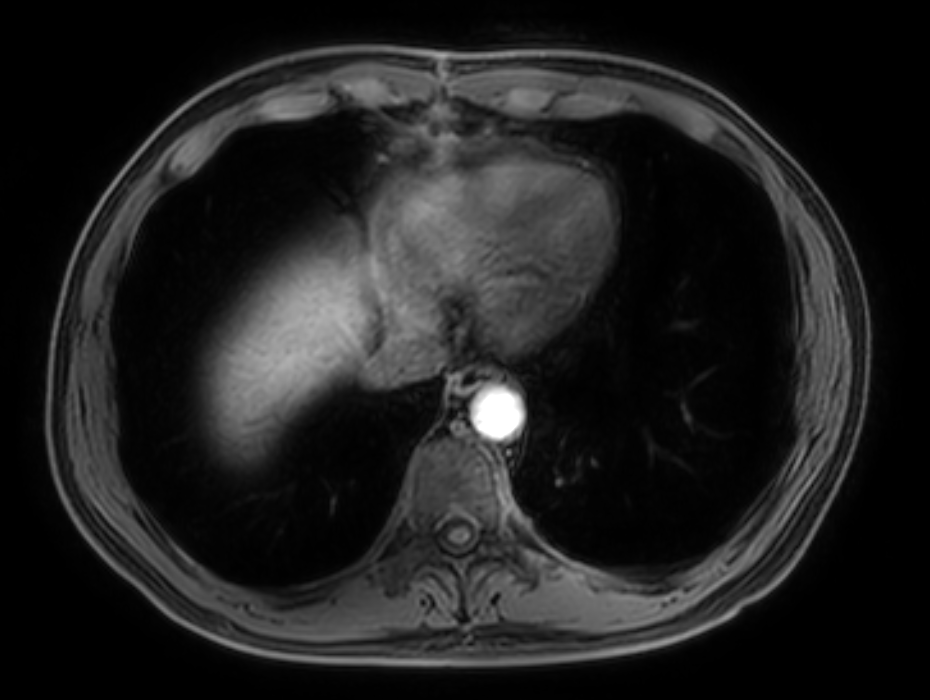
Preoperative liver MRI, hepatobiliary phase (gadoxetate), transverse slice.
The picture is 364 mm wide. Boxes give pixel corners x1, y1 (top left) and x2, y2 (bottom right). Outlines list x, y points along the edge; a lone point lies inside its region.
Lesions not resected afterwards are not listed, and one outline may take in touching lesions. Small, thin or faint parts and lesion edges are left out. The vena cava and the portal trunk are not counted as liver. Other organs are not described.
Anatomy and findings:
- Liver: outline 324,243 336,243 353,259 362,292 362,337 338,372 309,390 259,454 247,460 226,458 212,433 204,381 204,353 212,329 245,306 288,258
This slice passes through no resected lesion.